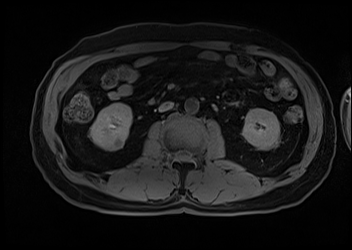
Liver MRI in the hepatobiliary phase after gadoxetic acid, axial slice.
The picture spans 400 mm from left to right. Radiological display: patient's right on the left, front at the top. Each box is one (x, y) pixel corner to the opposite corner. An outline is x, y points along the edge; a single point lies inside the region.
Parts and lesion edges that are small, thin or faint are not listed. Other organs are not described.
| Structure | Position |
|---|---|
| right paraspinal musculature | outline 150,167 169,170 177,174 177,183 168,196 164,198 133,198 117,193 109,187 109,181 116,172 138,172 |
| left paraspinal musculature | outline 208,165 216,166 228,173 240,173 252,177 259,182 259,187 255,192 243,197 218,202 201,201 195,197 188,188 187,176 192,171 203,172 |